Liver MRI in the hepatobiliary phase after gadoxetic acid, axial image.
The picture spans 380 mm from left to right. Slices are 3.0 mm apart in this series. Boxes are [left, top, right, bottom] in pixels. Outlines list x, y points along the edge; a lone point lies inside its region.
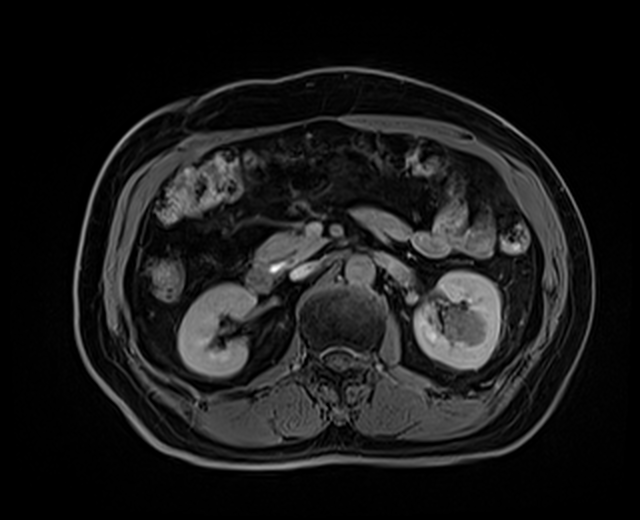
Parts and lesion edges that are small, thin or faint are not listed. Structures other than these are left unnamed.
The right back muscle group (paraspinal) occupies outline 298,384 306,388 331,388 337,398 335,403 327,406 327,425 311,437 302,439 284,435 277,445 238,443 218,435 206,423 208,410 216,404 255,402 274,390 277,392 284,386. Left back muscle group (paraspinal): outline 382,382 419,390 430,400 479,400 483,404 483,413 469,425 435,437 366,433 356,425 358,416 354,406 346,401 346,390 350,386 371,386 375,392.